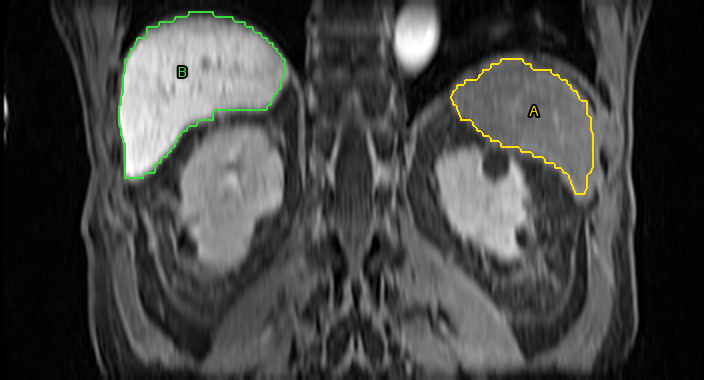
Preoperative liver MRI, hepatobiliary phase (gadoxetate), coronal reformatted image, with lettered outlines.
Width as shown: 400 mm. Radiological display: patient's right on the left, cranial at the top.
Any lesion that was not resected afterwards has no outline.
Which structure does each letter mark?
A: spleen
B: liver